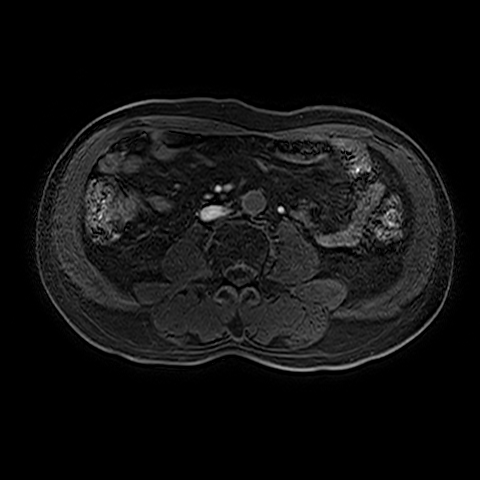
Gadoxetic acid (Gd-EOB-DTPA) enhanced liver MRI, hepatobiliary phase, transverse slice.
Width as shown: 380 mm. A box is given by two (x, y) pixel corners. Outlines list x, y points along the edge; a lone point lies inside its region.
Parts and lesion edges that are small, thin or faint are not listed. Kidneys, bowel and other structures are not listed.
{"right back muscle group (paraspinal)": "outline (190, 290) (199, 298) (223, 298) (233, 304) (234, 313) (220, 337) (211, 341) (200, 341) (199, 337) (190, 333) (189, 342) (178, 342) (160, 332) (153, 324) (154, 310) (161, 302) (164, 303) (178, 295) (185, 295)", "left back muscle group (paraspinal)": "outline (282, 294) (287, 294) (306, 305) (323, 309) (327, 320) (325, 330) (320, 337) (307, 344) (286, 347) (280, 346) (276, 338) (268, 343) (261, 343) (250, 335) (240, 317) (239, 307) (248, 305) (253, 308) (260, 303) (272, 302)"}